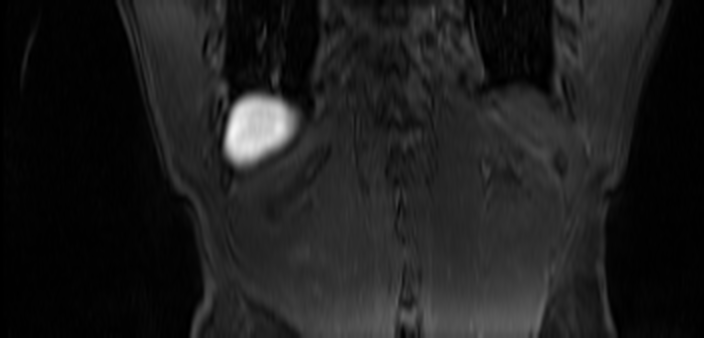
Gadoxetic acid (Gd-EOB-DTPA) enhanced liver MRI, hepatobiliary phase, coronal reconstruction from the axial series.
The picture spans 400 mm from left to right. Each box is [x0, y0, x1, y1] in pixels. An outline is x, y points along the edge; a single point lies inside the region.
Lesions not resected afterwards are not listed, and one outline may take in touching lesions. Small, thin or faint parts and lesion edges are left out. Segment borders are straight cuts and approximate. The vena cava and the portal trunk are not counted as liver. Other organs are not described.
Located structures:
- Liver: outline 247,95 266,95 269,100 280,100 289,112 291,125 276,147 269,147 259,157 245,157 239,163 228,151 226,138 234,107
No resected lesion lies on this slice.